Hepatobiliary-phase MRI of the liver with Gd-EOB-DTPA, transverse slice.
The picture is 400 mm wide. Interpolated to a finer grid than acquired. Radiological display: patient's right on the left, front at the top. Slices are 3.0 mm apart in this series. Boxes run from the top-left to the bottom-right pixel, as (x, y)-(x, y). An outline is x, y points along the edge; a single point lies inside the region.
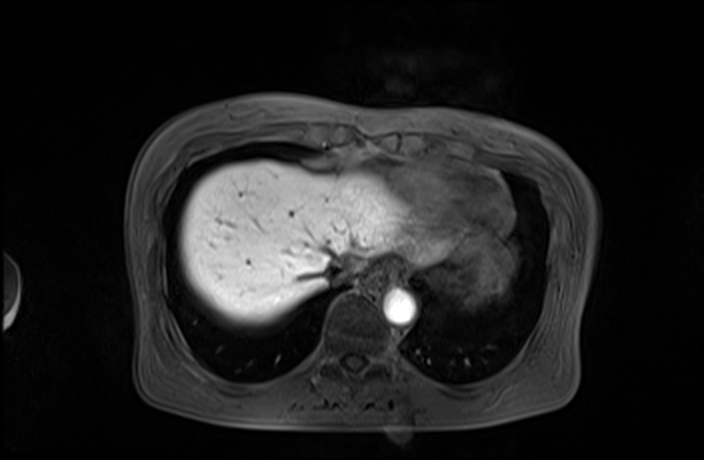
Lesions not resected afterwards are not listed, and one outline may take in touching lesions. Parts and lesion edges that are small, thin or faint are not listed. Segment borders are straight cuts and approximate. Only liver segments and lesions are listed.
{"S2": "(338, 176)-(453, 265)", "S4": "outline (256, 160) (277, 162) (337, 182) (341, 253) (328, 253) (222, 169) (228, 164)", "S7": "(188, 276)-(325, 323)", "S8": "outline (220, 168) (333, 256) (321, 275) (186, 273) (180, 255) (184, 208) (194, 188)"}
No resected lesion lies on this slice.